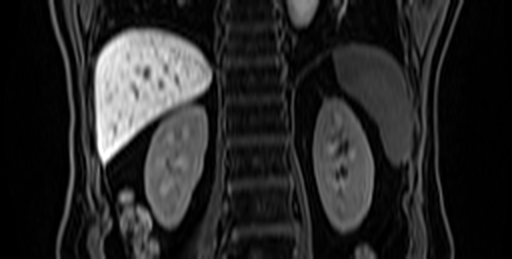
Gadoxetic acid (Gd-EOB-DTPA) enhanced liver MRI, hepatobiliary phase, coronal reformatted image.
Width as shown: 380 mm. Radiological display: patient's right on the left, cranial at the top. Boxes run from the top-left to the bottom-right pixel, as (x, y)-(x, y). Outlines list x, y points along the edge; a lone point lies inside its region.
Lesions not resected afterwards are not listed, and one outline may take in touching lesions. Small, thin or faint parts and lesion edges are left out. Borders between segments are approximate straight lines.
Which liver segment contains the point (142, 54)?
Segment 7.
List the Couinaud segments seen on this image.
Segments 6 and 7.
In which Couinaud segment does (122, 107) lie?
Segment 6.